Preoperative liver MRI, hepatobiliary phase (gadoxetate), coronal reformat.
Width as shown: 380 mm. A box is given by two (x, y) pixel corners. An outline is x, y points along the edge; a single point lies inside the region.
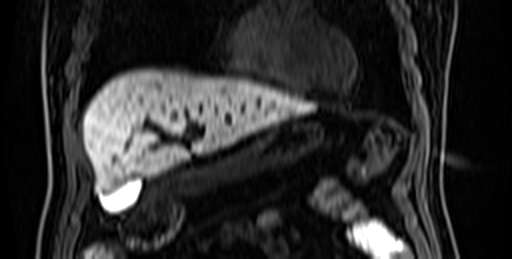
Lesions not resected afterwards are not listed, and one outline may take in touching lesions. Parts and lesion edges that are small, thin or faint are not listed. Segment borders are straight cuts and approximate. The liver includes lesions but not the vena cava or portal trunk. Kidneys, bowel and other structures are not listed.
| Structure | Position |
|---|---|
| liver | outline (134, 69) (177, 69) (197, 77) (246, 77) (312, 101) (315, 108) (255, 128) (208, 153) (197, 153) (194, 148) (206, 136) (206, 126) (191, 120) (182, 133) (165, 138) (187, 150) (184, 161) (160, 173) (125, 173) (96, 189) (96, 171) (84, 144) (86, 110) (109, 81) |